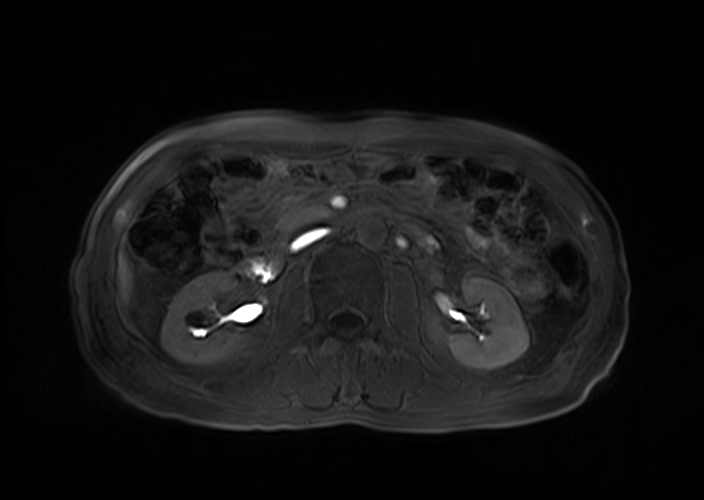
Liver MRI in the hepatobiliary phase after gadoxetic acid, transverse slice.
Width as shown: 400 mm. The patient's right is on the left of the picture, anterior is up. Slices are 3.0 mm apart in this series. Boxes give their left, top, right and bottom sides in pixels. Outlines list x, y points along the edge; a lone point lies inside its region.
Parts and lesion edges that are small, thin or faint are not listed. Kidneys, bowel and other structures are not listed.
{"right paraspinal musculature": "(317, 386)", "left paraspinal musculature": "(390, 382)"}